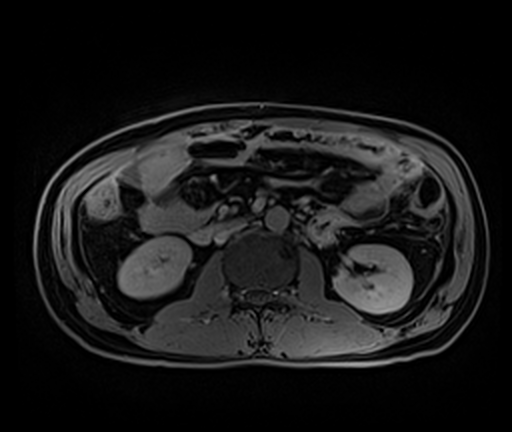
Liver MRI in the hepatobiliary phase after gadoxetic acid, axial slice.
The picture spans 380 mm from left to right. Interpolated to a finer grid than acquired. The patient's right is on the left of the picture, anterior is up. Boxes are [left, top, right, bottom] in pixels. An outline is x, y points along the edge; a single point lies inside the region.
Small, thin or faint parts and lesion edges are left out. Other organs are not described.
The right paraspinal muscle group (erector spinae) is seen at [146, 314, 255, 355]. The left paraspinal muscle group (erector spinae) is seen at [262, 316, 377, 357].